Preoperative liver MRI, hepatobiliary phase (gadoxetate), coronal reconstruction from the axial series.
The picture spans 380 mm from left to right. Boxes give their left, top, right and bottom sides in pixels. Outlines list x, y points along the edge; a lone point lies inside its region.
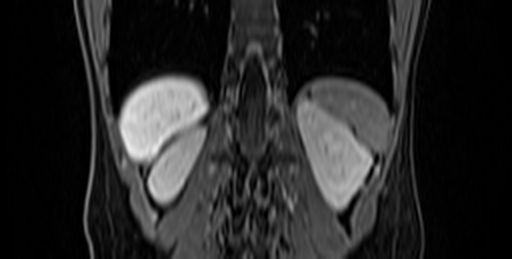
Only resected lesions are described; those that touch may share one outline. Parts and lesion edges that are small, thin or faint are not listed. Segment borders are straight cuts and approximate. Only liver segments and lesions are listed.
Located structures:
- Segment VI: left=120, top=105, right=205, bottom=157
- Segment VII: left=126, top=77, right=205, bottom=104